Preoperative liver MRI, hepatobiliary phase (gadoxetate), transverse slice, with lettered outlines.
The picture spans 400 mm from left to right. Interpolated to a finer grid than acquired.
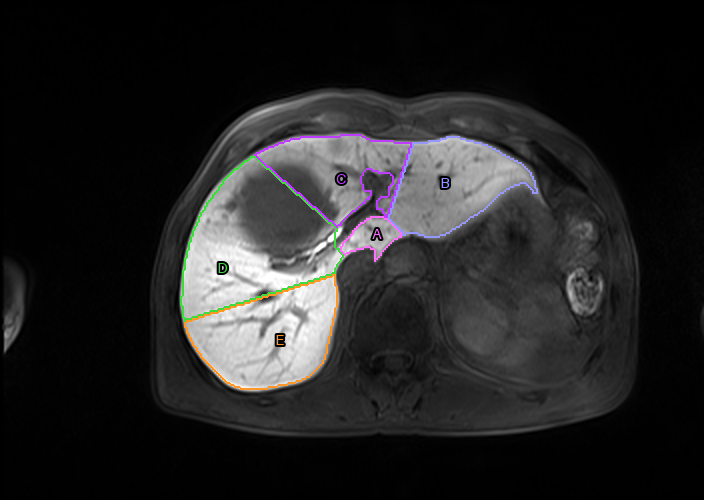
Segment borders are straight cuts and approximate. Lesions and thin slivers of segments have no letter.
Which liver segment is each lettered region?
A: S1
B: S3
C: S4
D: S5
E: S6